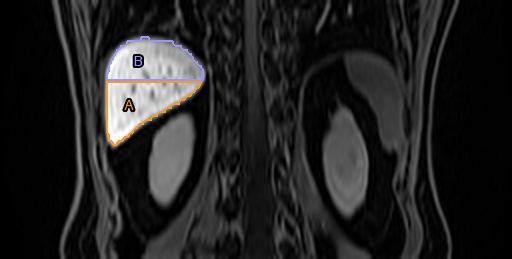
Liver MRI in the hepatobiliary phase after gadoxetic acid, coronal reformat, with lettered outlines.
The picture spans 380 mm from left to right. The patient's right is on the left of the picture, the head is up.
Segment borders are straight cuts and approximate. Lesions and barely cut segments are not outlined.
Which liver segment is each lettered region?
A: S6
B: S7